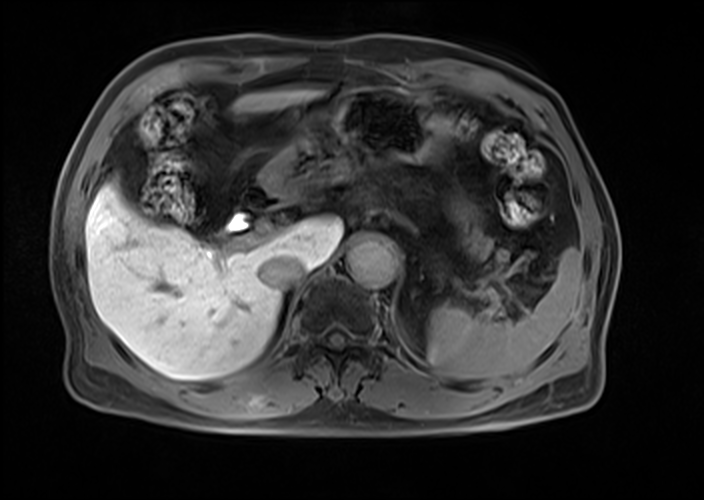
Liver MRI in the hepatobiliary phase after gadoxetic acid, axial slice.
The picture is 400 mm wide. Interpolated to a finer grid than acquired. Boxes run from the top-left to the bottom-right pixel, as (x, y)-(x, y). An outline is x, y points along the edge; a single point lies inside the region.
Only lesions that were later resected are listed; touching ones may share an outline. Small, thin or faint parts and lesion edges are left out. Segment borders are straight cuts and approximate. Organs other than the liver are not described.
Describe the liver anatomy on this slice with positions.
Segment I (caudate lobe) is seen at (262, 216)-(343, 271). Segment III (left lateral section, inferior) is seen at (232, 88)-(325, 113). Segment V (right anterior section, inferior) occupies (84, 182)-(265, 311). Segment VI (right posterior section, inferior) occupies outline (256, 288) (281, 288) (281, 309) (273, 335) (255, 361) (231, 375) (215, 379) (176, 381) (160, 375) (108, 329) (98, 315) (98, 310) (121, 312).
No resected lesion lies on this slice.